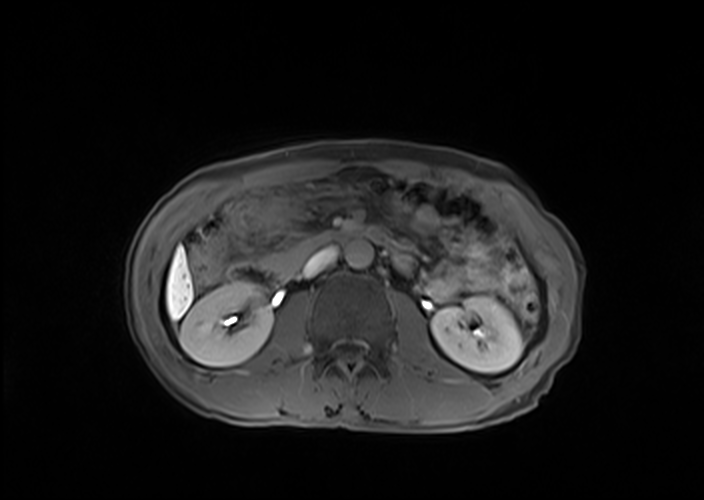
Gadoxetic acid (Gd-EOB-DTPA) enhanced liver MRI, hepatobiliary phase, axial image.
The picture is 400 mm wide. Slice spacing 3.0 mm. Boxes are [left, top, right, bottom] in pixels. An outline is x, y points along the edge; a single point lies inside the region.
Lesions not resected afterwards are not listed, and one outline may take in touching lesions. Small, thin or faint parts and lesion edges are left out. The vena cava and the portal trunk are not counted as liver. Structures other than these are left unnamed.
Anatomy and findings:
- Liver: [168, 244, 193, 319]
- Right paraspinal musculature: (295, 391)
- Left paraspinal musculature: [356, 370, 491, 419]
No lesion that was later resected is cut by this slice.